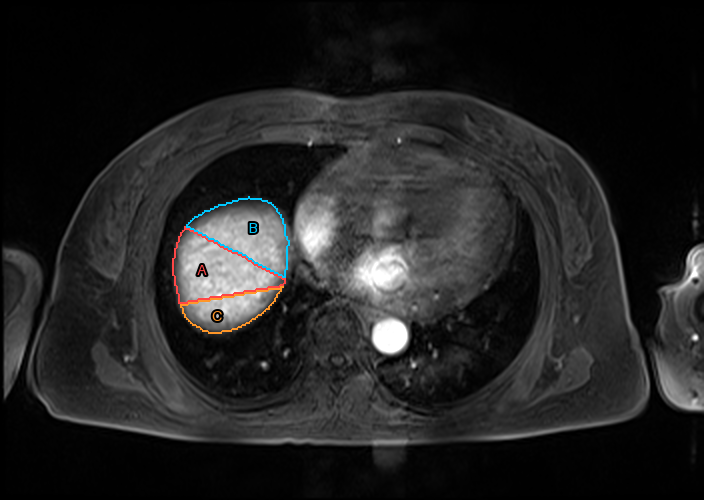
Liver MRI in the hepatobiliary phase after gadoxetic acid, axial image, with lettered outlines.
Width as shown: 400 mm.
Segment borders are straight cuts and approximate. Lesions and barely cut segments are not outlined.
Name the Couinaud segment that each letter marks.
A: Couinaud segment VIII
B: Couinaud segment IV
C: Couinaud segment VII